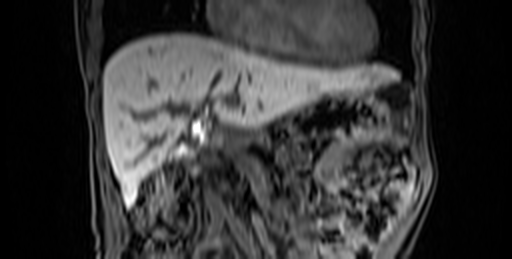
Preoperative liver MRI, hepatobiliary phase (gadoxetate), coronal reformatted image.
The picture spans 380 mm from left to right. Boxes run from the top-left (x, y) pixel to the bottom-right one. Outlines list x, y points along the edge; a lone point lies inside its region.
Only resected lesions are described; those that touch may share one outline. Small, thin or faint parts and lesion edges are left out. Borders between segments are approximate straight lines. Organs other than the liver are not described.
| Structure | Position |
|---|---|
| Couinaud segment II | outline 240,49 243,53 267,57 269,61 311,65 313,69 389,65 395,69 397,79 363,88 360,92 327,92 314,100 242,100 238,95 |
| Couinaud segment III | outline 242,101 307,101 307,104 299,104 297,108 291,108 289,112 283,112 267,124 259,124 257,128 240,128 238,124 228,124 228,114 231,109 239,109 |
| Couinaud segment IV | outline 222,45 231,45 233,49 239,49 237,92 221,98 229,110 227,120 220,120 212,108 212,102 206,100 206,94 214,83 216,57 |
| Couinaud segment V | outline 122,101 185,101 185,104 167,106 167,112 184,117 185,124 163,160 141,179 137,193 129,205 124,201 122,187 110,160 110,146 116,144 118,132 110,118 |
| Couinaud segment VI | outline 104,101 121,101 121,104 117,104 115,106 115,112 113,112 109,118 111,124 114,125 117,130 115,134 115,144 109,146 109,153 108,146 106,144 106,130 104,128 |
| Couinaud segment VII | outline 161,32 165,33 163,39 154,48 146,48 135,61 135,71 123,90 121,100 104,100 104,69 110,57 131,40 159,36 |
| Couinaud segment VIII | outline 167,32 188,32 190,36 206,36 208,40 221,41 221,47 215,57 213,83 205,94 205,100 122,100 124,90 136,71 136,61 146,49 154,49 |